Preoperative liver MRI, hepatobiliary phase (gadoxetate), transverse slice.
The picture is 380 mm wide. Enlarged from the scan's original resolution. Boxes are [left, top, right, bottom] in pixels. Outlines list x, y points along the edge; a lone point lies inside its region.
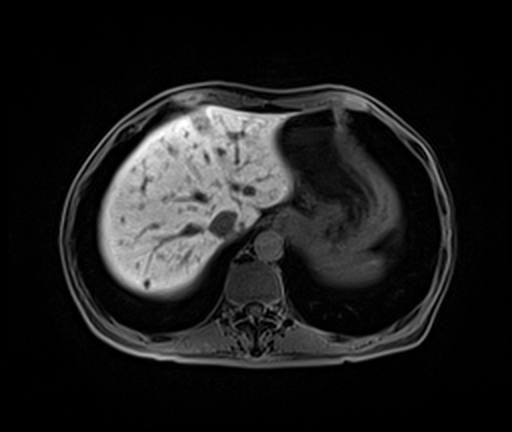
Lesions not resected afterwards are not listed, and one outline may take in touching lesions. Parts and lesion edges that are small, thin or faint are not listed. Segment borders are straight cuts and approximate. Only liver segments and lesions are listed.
On this slice:
- S1: (248, 216)
- S2: (242, 166)
- S4: (177, 147)
- S7: (168, 265)
- S8: (142, 202)
No resected lesion lies on this slice.